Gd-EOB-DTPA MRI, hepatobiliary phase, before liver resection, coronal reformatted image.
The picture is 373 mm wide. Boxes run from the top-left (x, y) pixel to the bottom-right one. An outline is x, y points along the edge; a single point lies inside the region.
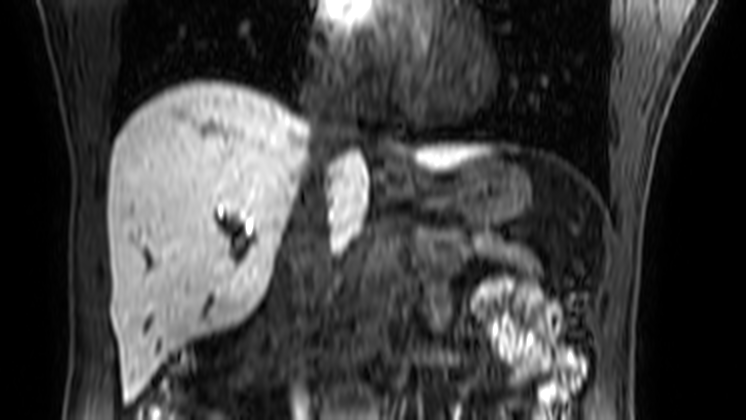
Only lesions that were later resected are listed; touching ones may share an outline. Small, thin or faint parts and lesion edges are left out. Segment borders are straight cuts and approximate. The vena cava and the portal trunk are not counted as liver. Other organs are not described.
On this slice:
- Liver: (108, 76) to (309, 399) and (322, 148) to (371, 255) and (410, 140) to (499, 171)